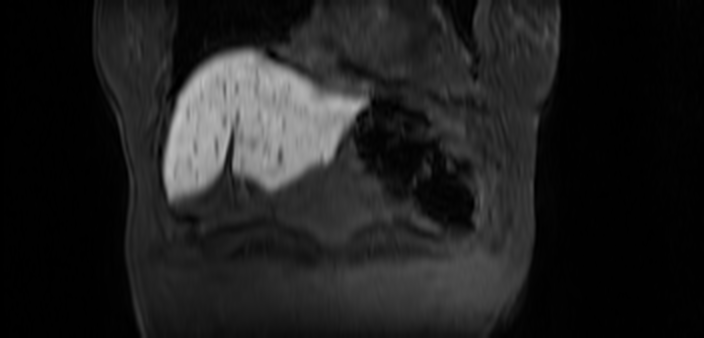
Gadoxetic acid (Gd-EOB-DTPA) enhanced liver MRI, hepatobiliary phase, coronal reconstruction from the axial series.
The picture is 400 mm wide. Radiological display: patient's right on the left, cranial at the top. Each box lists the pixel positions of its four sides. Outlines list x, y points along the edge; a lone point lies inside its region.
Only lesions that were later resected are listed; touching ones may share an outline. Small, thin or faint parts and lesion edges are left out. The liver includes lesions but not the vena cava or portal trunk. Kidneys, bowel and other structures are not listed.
The liver lies at outline (217, 53) (254, 53) (299, 79) (310, 79) (323, 95) (364, 95) (365, 104) (351, 117) (331, 162) (305, 168) (277, 194) (262, 194) (257, 179) (234, 172) (234, 143) (230, 142) (219, 178) (203, 184) (197, 194) (187, 194) (188, 205) (173, 205) (162, 178) (168, 128) (194, 70).
No resected lesion lies on this slice.